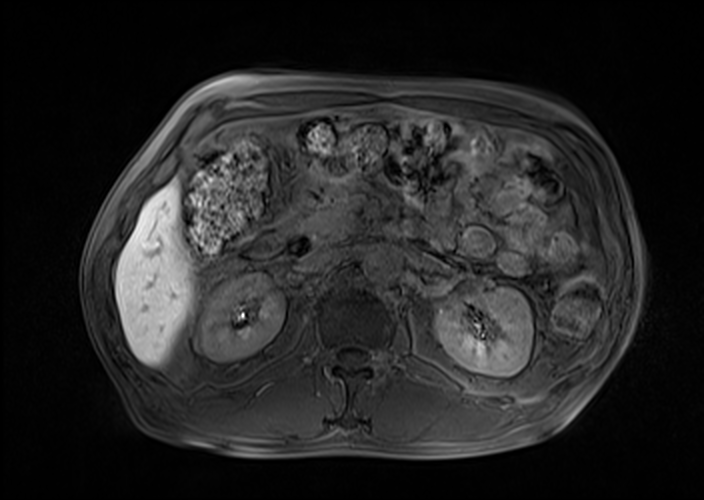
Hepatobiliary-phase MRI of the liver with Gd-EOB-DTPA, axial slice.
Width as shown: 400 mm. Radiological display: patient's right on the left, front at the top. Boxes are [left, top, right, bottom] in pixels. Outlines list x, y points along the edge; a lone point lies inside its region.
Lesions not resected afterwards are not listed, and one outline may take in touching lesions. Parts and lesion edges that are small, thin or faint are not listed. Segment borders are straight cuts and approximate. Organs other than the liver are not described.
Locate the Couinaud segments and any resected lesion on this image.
Segment V (right anterior section, inferior) is seen at [118, 178, 187, 269]. Segment VI (right posterior section, inferior): [116, 268, 191, 367].
This slice passes through no resected lesion.